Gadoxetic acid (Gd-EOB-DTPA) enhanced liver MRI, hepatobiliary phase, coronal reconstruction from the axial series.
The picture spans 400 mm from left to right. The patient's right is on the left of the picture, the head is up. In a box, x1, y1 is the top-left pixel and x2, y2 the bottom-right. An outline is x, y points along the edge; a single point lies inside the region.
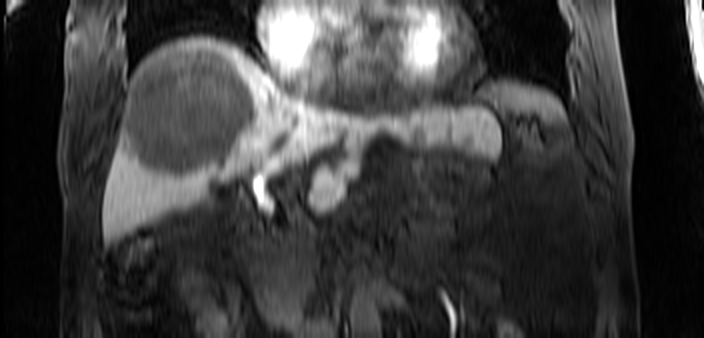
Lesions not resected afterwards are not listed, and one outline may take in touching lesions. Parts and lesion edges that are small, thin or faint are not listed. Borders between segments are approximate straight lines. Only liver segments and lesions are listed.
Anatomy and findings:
- Segment I: outline 321,164 335,164 337,172 347,180 345,199 328,216 317,216 308,204 312,180
- Segment II: outline 415,106 450,106 452,110 455,106 484,106 501,133 501,146 425,147 423,142 405,142 392,131 375,131 362,147 336,146 342,135 342,116 366,116 369,121 371,116 404,116
- Segment III: outline 346,148 361,148 357,159 359,167 352,179 345,179 336,167 339,158 348,157 and outline 464,148 499,148 501,157 464,157
- Segment IV: outline 280,95 317,111 340,111 341,135 334,147 321,147 302,163 281,163 268,173 258,173 268,167 269,158 278,157
- Segment V: outline 111,169 257,169 257,173 239,173 236,179 210,179 206,200 197,200 184,210 161,210 162,221 135,226 132,231 123,233 120,242 105,242 104,196
- Segment VIII: outline 193,32 238,42 251,61 259,64 261,72 279,95 277,157 269,157 266,168 112,168 130,80 140,59 159,42 170,42 173,37 190,37
- Hepatic lesion: outline 196,48 215,48 235,59 255,109 226,163 217,163 208,173 159,179 156,173 137,168 130,149 122,146 122,117 132,104 130,80 146,67 143,58 152,58 155,53 194,53; in segment VIII; measuring 82 mm on this slice; darker than the surrounding parenchyma